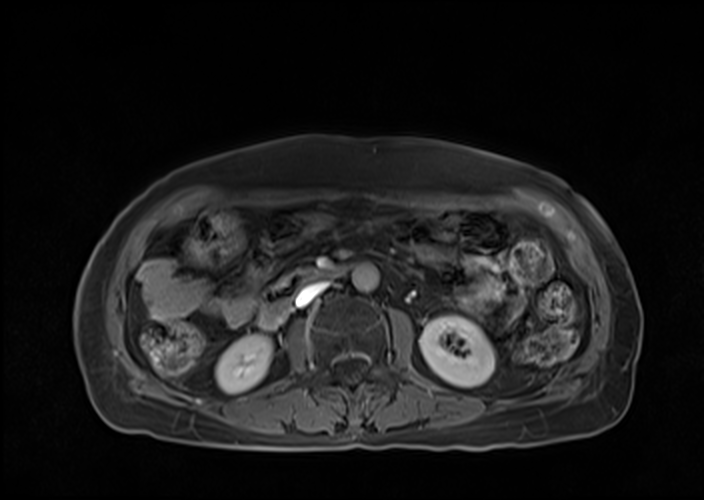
Gd-EOB-DTPA MRI, hepatobiliary phase, before liver resection, axial slice.
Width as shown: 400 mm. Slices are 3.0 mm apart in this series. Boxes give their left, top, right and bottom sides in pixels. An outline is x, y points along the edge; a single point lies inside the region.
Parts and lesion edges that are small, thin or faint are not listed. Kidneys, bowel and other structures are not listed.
{"right paraspinal muscle group (erector spinae)": "outline (290, 392) (305, 392) (310, 396) (335, 394) (343, 400) (345, 413) (333, 431) (302, 431) (293, 423) (284, 425) (281, 431) (262, 431) (228, 419) (224, 411) (232, 404) (273, 400)", "left paraspinal muscle group (erector spinae)": "outline (404, 386) (438, 398) (477, 400) (481, 411) (471, 419) (451, 425) (430, 425) (429, 419) (412, 419) (403, 425) (380, 429) (366, 415) (366, 394) (387, 392) (393, 400)"}